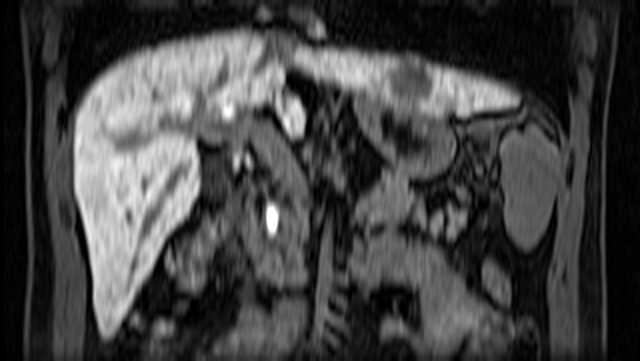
Liver MRI in the hepatobiliary phase after gadoxetic acid, coronal reformatted image.
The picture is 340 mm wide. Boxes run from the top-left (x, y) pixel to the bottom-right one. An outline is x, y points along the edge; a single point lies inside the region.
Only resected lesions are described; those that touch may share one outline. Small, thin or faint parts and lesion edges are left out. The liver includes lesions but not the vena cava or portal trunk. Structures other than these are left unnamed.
Findings:
- Liver: outline 187,34 254,34 298,39 303,51 410,56 429,68 496,79 517,105 492,112 391,106 332,78 313,78 291,55 285,83 301,102 303,133 293,140 267,101 191,125 197,195 163,238 115,331 103,337 74,184 76,119 107,68
- Spleen: (500, 130) to (559, 247)
- Lesion: (386, 56) to (433, 106); 28 mm across on this slice; hypointense relative to the liver